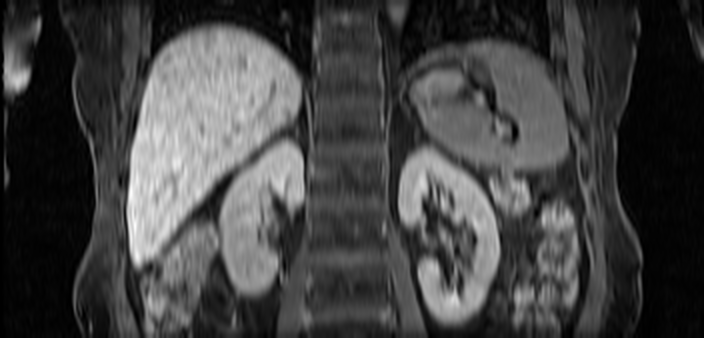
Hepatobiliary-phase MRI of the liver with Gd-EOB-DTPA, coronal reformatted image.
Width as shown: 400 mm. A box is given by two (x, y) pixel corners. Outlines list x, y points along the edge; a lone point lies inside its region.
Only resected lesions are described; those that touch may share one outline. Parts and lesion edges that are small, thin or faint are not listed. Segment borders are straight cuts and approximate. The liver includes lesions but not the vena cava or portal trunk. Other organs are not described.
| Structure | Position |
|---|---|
| liver | (126, 26)-(299, 268) |
| spleen | outline (483, 42) (510, 42) (534, 53) (529, 61) (557, 96) (565, 151) (548, 168) (475, 163) (433, 136) (418, 114) (417, 100) (428, 100) (439, 111) (480, 111) (507, 148) (520, 141) (518, 122) (498, 104) (496, 85) (482, 61) |
No resected lesion lies on this slice.